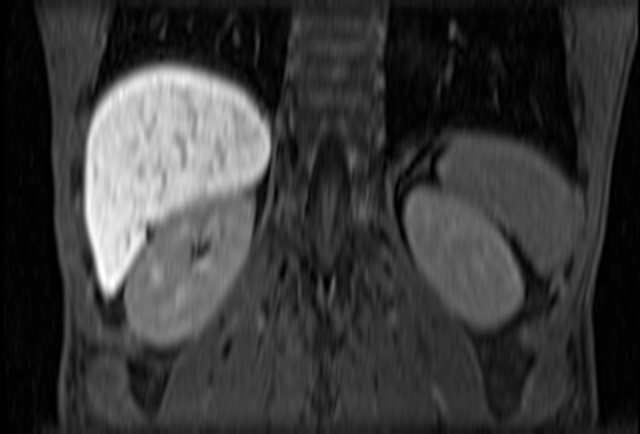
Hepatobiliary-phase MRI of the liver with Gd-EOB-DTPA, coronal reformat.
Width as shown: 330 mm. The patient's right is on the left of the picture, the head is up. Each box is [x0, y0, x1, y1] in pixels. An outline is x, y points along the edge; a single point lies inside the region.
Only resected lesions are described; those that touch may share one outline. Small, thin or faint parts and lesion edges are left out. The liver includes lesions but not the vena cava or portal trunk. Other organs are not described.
The liver occupies outline 143,68 214,68 217,75 238,81 263,116 271,154 260,182 247,182 244,189 209,189 200,202 187,202 174,216 165,216 162,223 147,232 123,283 112,297 103,297 90,256 92,245 88,242 84,215 84,144 90,116 96,113 102,96 121,75 140,75. The spleen is seen at outline 451,136 520,142 563,177 557,188 569,205 569,235 554,263 535,263 522,238 503,230 488,202 446,195 438,171.
This slice passes through no resected lesion.